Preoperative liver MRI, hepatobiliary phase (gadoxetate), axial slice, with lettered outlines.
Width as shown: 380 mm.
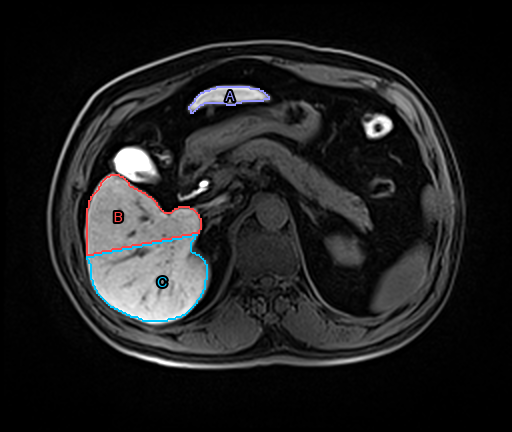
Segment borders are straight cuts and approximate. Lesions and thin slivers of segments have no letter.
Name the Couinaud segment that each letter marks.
A: segment III
B: segment V
C: segment VI